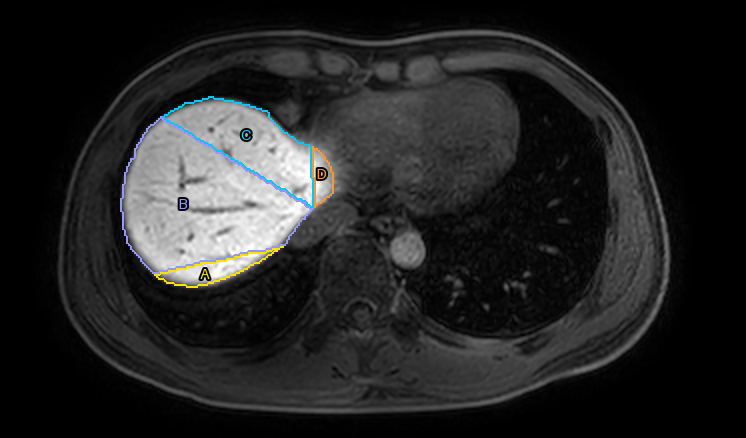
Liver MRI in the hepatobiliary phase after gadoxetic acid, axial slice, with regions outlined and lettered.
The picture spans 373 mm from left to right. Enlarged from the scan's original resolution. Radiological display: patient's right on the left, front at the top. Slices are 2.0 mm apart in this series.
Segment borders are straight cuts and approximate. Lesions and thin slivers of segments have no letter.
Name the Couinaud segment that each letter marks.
A: segment VII
B: segment VIII
C: segment IV
D: segment II